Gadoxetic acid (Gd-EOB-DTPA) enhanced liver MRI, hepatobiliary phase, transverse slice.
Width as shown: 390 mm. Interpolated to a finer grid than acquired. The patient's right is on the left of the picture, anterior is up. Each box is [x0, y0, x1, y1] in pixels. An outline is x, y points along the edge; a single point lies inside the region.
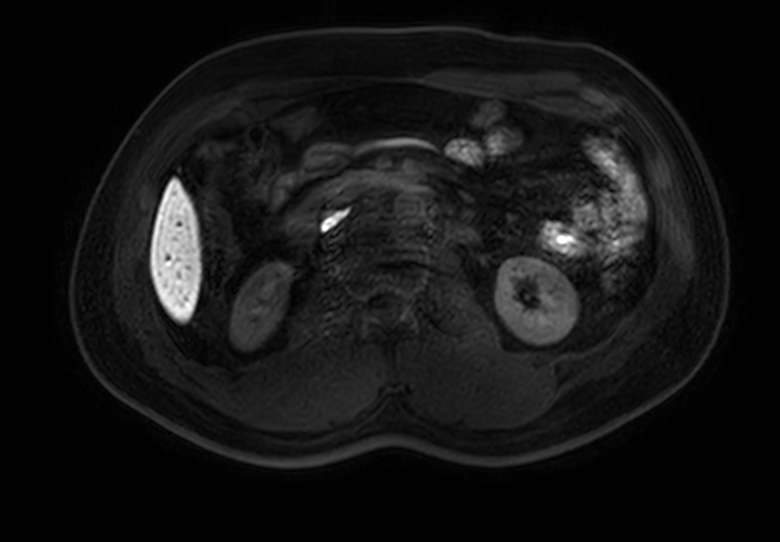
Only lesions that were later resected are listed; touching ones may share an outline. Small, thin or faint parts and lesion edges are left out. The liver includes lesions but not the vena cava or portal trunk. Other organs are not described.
{"liver": "[150, 176, 201, 323]", "right back muscle group (paraspinal)": "[226, 330, 387, 431]", "left back muscle group (paraspinal)": "[404, 324, 553, 429]"}
This slice passes through no resected lesion.